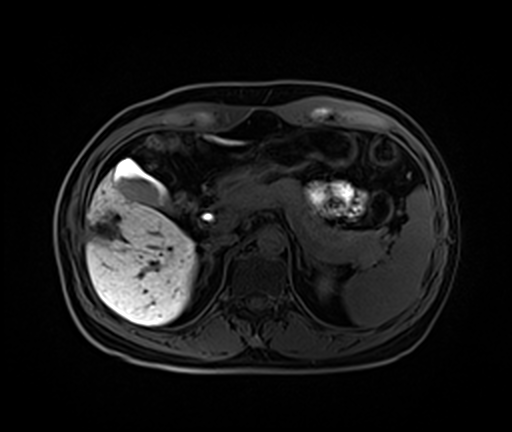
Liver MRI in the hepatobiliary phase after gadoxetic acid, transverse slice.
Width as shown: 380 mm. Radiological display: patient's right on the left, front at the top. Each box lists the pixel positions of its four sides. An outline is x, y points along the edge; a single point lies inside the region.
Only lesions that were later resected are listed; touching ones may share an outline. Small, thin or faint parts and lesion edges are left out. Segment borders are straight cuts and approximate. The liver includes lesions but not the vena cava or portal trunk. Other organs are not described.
The liver lies at left=86, top=176, right=195, bottom=325. Spleen: outline (418, 188) (427, 190) (433, 214) (427, 265) (419, 285) (401, 311) (373, 323) (358, 323) (346, 309) (344, 288) (354, 278) (388, 261) (394, 242) (410, 221) (408, 200). The liver lesion is seen at left=86, top=218, right=121, bottom=241, lying in segment V, measuring 30 mm on this slice, hypointense to the surrounding liver.